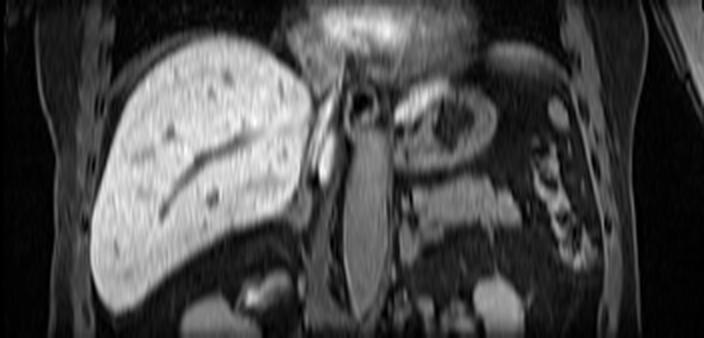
Liver MRI in the hepatobiliary phase after gadoxetic acid, coronal reconstruction from the axial series.
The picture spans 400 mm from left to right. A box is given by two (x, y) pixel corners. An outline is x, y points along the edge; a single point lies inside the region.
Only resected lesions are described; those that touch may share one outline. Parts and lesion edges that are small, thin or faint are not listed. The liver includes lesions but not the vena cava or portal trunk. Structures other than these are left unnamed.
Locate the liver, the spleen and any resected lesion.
The liver is seen at outline (211, 32) (252, 37) (259, 48) (265, 48) (303, 80) (313, 107) (307, 122) (313, 141) (299, 159) (299, 178) (291, 199) (276, 216) (221, 231) (203, 252) (193, 252) (171, 268) (138, 305) (129, 305) (120, 316) (113, 316) (98, 294) (90, 267) (92, 207) (112, 138) (128, 96) (140, 80) (191, 37) (208, 37) and point (329, 145) and outline (414, 85) (447, 85) (447, 88) (440, 99) (435, 99) (426, 110) (419, 110) (413, 120) (394, 120) (398, 114) (396, 107) (408, 98). The spleen occupies outline (549, 100) (558, 100) (559, 104) (563, 107) (567, 117) (564, 126) (561, 126) (558, 120) (552, 120) (552, 112) (548, 104).